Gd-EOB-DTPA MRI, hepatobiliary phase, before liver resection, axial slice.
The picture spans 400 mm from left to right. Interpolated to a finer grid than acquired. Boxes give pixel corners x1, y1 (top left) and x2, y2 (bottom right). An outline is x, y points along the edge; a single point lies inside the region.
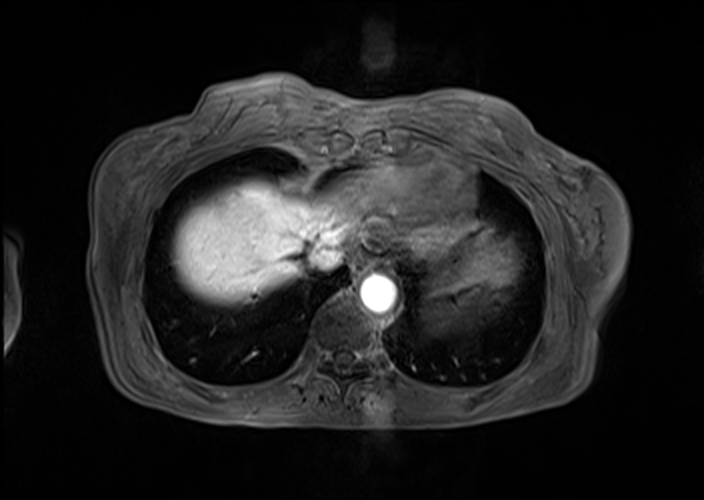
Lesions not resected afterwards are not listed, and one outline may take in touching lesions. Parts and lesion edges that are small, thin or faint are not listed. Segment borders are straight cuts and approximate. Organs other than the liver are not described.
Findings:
- Segment I: outline 314,248 335,248 339,250 341,252 341,263 331,269 324,269 310,263 310,252
- Segment II: outline 326,204 343,212 349,222 349,237 339,247 316,247 314,245 314,238 318,233
- Segment IV: outline 250,184 273,186 290,198 325,204 317,233 303,248 305,255 238,189
- Segment VII: outline 218,266 299,266 299,271 247,301 222,301 196,291 176,269
- Segment VIII: outline 234,188 305,256 299,265 176,267 174,246 182,222 192,212
No resected lesion lies on this slice.